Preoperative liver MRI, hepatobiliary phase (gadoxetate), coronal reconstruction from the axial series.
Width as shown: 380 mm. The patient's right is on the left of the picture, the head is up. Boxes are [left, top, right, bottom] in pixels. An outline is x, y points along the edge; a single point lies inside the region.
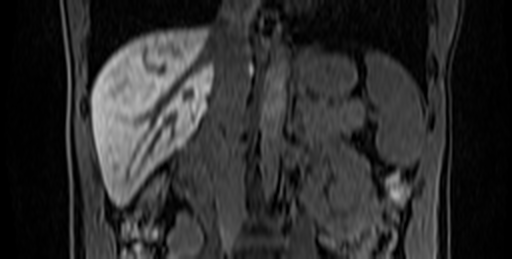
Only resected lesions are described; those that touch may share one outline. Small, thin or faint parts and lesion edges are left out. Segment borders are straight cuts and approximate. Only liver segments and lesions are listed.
Located structures:
- Segment V: (121, 121)
- Segment VIII: (173, 61)
This slice passes through no resected lesion.